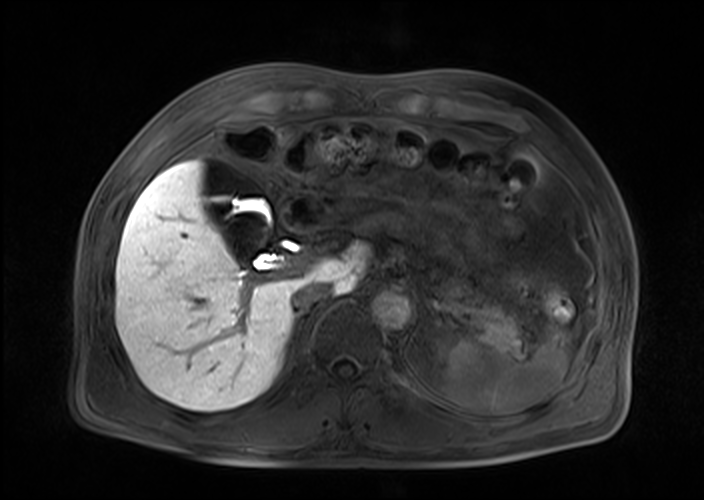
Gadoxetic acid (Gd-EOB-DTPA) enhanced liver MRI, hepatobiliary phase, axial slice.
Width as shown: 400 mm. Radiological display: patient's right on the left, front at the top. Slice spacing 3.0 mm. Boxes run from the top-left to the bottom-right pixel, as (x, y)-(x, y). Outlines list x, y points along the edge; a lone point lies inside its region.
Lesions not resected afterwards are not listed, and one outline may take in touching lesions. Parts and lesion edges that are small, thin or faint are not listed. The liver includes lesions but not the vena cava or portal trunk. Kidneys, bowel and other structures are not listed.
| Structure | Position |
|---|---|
| liver | outline (190, 162) (199, 166) (203, 217) (225, 244) (246, 284) (299, 282) (320, 262) (341, 258) (352, 244) (367, 246) (365, 265) (347, 293) (336, 293) (331, 283) (310, 281) (289, 296) (291, 323) (271, 383) (249, 401) (211, 411) (182, 407) (154, 393) (138, 375) (116, 325) (116, 262) (128, 216) (160, 174) |
| spleen | (448, 342)-(563, 409) |